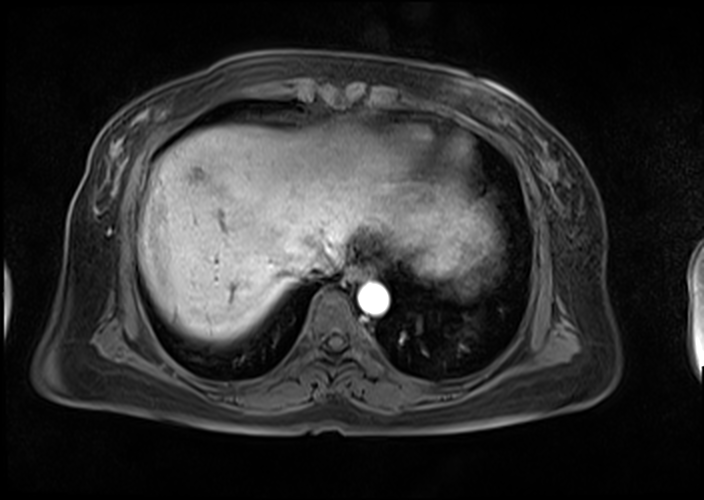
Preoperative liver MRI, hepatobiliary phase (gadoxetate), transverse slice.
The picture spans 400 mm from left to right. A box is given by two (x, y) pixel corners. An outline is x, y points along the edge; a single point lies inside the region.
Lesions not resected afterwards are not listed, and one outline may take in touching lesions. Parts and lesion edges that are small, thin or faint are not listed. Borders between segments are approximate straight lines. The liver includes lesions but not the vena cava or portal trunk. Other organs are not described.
Findings:
- Liver: (140, 128)-(383, 339)
- Focal liver lesion: (190, 166)-(205, 183); lying in S8; measuring 11 mm on this slice; hypointense relative to the liver